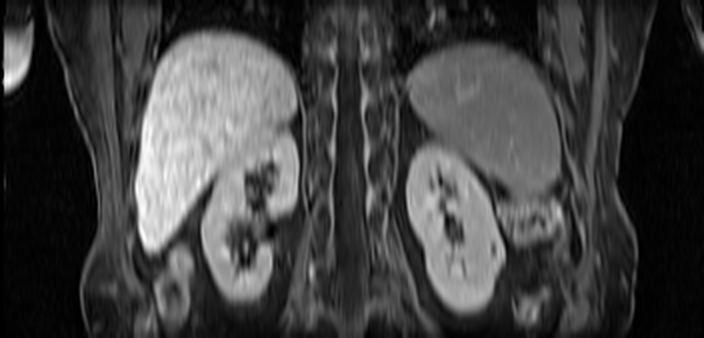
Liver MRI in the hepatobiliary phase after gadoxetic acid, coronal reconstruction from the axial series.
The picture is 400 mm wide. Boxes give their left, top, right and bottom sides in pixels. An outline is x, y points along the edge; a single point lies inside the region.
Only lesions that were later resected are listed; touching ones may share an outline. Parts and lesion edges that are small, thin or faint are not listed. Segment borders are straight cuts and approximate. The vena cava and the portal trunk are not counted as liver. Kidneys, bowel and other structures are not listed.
Liver: left=134, top=32, right=295, bottom=252. The spleen lies at left=410, top=42, right=557, bottom=194.